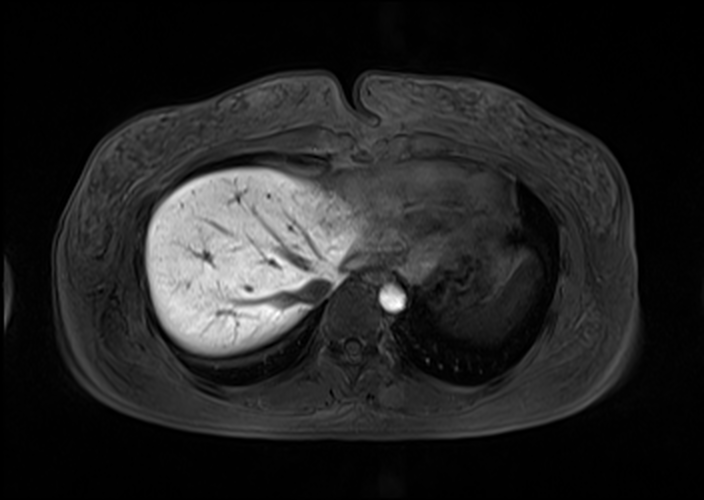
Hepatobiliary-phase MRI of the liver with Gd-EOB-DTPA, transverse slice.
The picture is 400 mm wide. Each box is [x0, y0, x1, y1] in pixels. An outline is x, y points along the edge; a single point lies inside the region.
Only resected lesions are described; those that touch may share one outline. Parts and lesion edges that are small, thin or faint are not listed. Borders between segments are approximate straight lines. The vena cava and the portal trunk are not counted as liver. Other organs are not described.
Liver: outline 236,168 277,168 329,186 354,208 369,214 375,227 363,247 339,264 343,274 339,285 310,279 295,290 295,301 307,304 307,311 287,331 251,349 212,357 182,347 164,329 146,277 146,232 152,214 168,194 192,178.
No resected lesion lies on this slice.